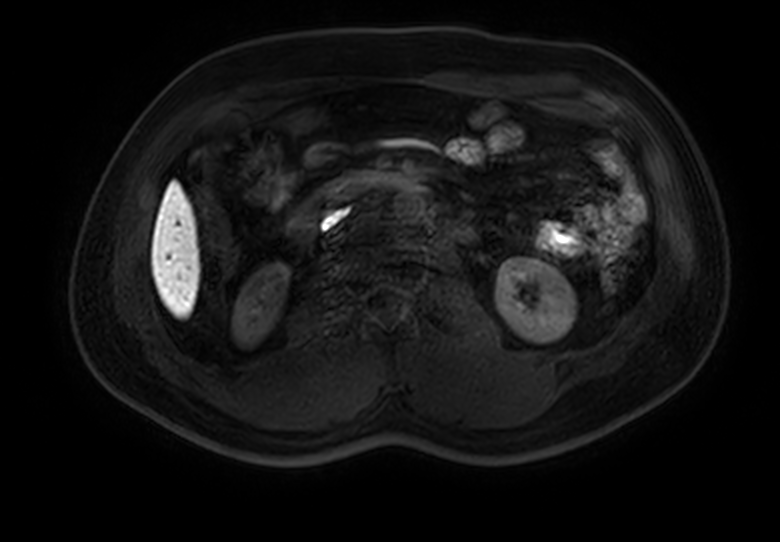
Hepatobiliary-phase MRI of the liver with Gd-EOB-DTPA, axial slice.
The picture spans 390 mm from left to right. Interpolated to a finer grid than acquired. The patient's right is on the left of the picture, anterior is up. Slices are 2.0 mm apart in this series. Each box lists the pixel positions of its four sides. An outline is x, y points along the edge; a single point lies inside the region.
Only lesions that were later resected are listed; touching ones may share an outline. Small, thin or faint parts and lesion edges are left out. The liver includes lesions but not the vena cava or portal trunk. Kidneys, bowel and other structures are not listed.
The liver is seen at left=150, top=180, right=199, bottom=319. The right paraspinal muscle group (erector spinae) is seen at left=220, top=340, right=387, bottom=427. The left paraspinal muscle group (erector spinae) lies at left=404, top=324, right=555, bottom=423.
This slice passes through no resected lesion.